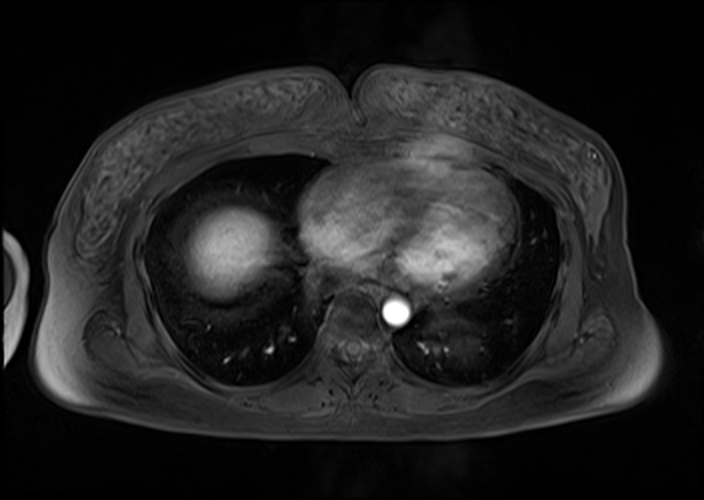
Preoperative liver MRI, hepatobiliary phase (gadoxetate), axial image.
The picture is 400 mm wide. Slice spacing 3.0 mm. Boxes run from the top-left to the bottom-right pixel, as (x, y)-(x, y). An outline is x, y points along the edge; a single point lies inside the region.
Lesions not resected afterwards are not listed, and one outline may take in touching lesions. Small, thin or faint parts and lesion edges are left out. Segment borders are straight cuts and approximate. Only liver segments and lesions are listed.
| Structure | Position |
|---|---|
| segment VII (right posterior section, superior) | outline (200, 294) (247, 294) (247, 295) (245, 297) (242, 297) (241, 299) (238, 299) (237, 301) (228, 301) (227, 303) (222, 303) (221, 301) (212, 301) (211, 299) (206, 299) (205, 297) (202, 297) |
| segment VIII (right anterior section, superior) | outline (222, 206) (255, 208) (279, 232) (277, 265) (267, 281) (251, 293) (198, 293) (186, 277) (186, 234) (206, 212) |
No lesion that was later resected is cut by this slice.